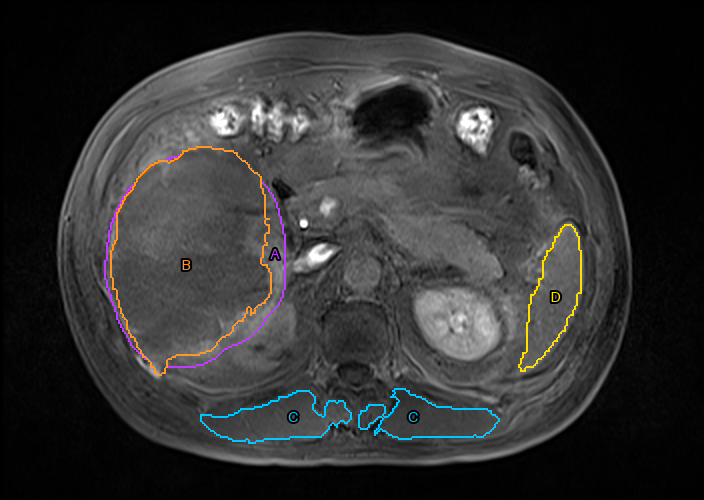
Hepatobiliary-phase MRI of the liver with Gd-EOB-DTPA, axial slice, with regions outlined and lettered.
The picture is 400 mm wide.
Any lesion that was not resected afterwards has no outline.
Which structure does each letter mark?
A: liver
B: lesion (later resected)
C: paraspinal muscle group
D: spleen